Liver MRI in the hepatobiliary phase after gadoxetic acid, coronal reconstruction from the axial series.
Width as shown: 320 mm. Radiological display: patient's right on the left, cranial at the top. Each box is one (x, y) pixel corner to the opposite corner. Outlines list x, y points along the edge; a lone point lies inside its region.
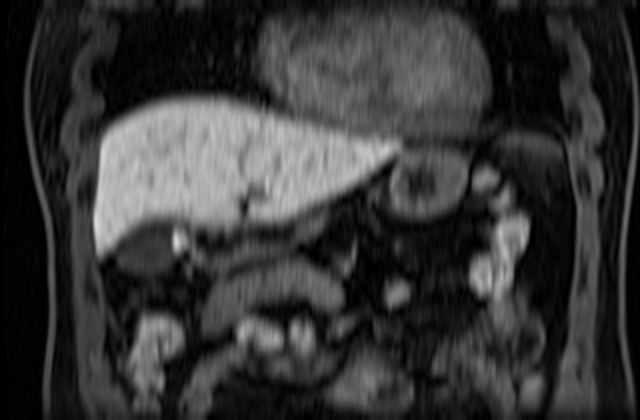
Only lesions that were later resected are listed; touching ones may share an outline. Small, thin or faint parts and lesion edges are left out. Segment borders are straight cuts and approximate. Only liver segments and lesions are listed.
Segment II occupies outline 290,120 293,126 328,126 331,133 390,133 393,140 399,141 399,152 389,153 370,174 363,174 350,188 341,188 338,195 266,195 288,152. Segment III is seen at (250, 196) to (325, 223). Segment IV occupies (124, 98) to (289, 230). Segment V lies at (94, 209) to (125, 251). Segment VIII occupies outline 119,119 129,120 131,134 131,138 125,141 127,152 123,155 125,209 97,209 100,148 104,134 110,131 111,126 116,126.
No resected lesion lies on this slice.